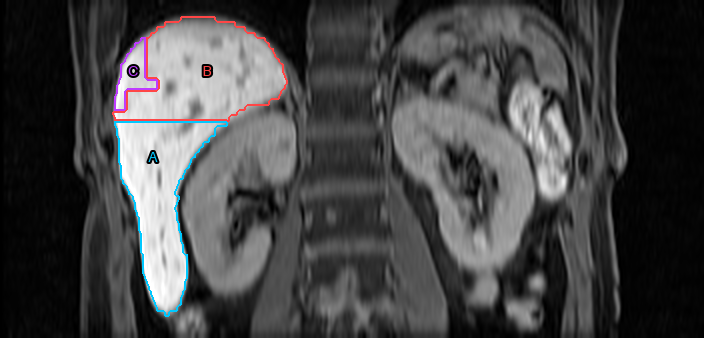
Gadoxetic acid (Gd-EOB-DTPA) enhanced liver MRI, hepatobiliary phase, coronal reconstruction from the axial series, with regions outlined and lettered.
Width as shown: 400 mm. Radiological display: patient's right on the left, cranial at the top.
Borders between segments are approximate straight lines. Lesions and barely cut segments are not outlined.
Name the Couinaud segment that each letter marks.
A: segment VI (right posterior section, inferior)
B: segment VII (right posterior section, superior)
C: segment VIII (right anterior section, superior)